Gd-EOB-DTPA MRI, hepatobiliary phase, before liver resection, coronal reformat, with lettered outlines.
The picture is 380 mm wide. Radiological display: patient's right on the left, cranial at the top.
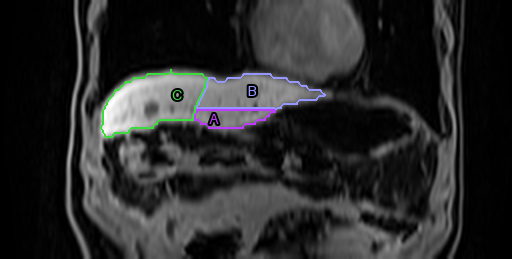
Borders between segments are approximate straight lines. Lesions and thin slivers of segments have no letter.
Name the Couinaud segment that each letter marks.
A: segment 3
B: segment 2
C: segment 4